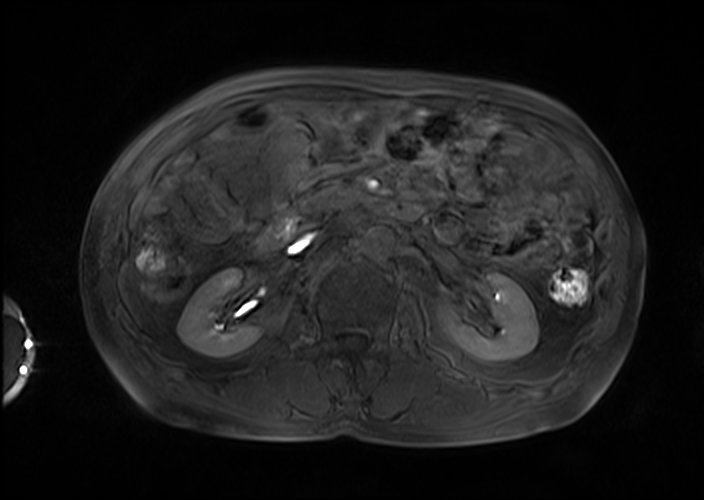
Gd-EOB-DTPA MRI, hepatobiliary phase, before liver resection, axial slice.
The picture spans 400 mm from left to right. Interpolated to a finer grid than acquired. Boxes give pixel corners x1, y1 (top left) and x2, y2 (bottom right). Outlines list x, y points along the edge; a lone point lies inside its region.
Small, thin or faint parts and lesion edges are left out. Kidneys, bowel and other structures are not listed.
The right paraspinal muscle group is seen at (288, 385). The left paraspinal muscle group lies at (427, 395).